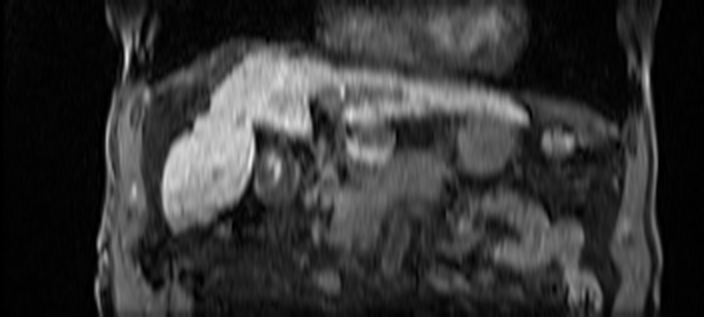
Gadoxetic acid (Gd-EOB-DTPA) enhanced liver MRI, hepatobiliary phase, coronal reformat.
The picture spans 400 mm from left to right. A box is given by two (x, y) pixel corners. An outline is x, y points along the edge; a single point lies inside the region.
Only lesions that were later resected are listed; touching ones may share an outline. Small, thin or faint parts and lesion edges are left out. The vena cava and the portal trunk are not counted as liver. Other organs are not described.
The liver lies at outline (251, 53) (290, 53) (331, 69) (388, 69) (439, 85) (493, 85) (527, 120) (429, 105) (414, 115) (343, 121) (346, 99) (311, 94) (309, 130) (281, 131) (258, 121) (241, 194) (217, 205) (206, 221) (174, 231) (162, 199) (166, 159) and point (368, 142). Hepatic lesion: (354, 127)-(395, 152), longest diameter 24 mm here, hypointense relative to the liver.